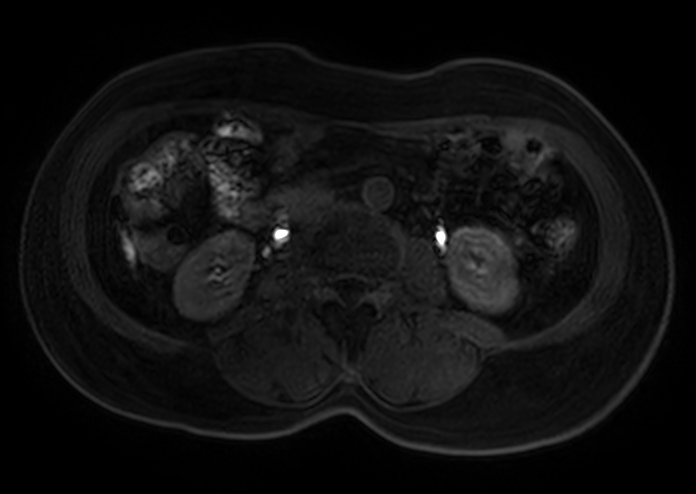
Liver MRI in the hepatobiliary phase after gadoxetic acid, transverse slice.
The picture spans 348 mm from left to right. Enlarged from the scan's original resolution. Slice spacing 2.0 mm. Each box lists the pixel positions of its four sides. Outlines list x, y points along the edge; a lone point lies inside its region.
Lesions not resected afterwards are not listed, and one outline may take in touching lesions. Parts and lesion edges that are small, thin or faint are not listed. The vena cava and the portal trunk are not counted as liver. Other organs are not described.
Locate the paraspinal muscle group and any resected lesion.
The right paraspinal muscle group lies at outline (298, 310) (315, 316) (335, 342) (335, 371) (315, 395) (292, 399) (287, 393) (280, 393) (275, 401) (258, 401) (222, 375) (220, 356) (226, 342) (268, 316) (283, 314) (288, 322) (295, 322). The left paraspinal muscle group occupies outline (392, 310) (403, 316) (408, 328) (414, 324) (439, 324) (475, 348) (475, 367) (457, 389) (437, 399) (407, 401) (388, 401) (372, 389) (364, 377) (364, 338).
This slice passes through no resected lesion.